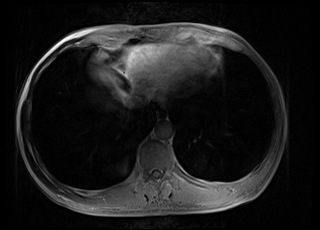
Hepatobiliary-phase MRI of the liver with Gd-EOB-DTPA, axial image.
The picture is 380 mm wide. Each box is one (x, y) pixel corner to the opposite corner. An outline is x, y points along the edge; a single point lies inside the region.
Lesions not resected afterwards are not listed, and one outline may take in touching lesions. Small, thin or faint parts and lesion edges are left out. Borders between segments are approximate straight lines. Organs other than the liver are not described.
Segment 2 is seen at (129, 45) to (166, 71).
This slice passes through no resected lesion.